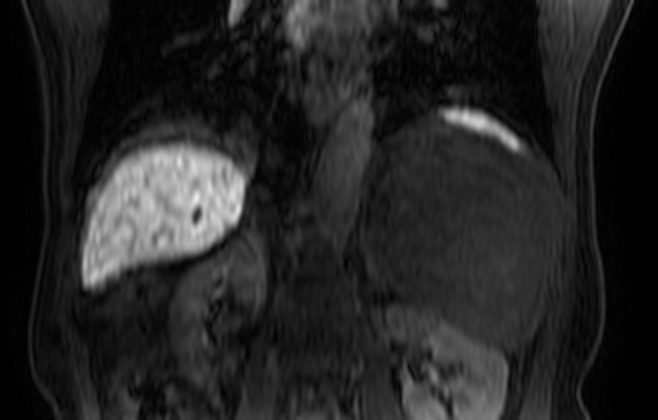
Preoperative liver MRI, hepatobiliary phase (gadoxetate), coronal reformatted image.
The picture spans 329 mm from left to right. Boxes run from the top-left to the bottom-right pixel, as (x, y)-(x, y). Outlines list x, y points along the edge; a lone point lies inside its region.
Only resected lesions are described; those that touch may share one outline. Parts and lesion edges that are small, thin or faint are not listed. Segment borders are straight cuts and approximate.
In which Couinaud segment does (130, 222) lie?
Couinaud segment VI.
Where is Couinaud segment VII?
Outline (167, 140) (198, 140) (201, 144) (210, 144) (213, 152) (224, 152) (237, 168) (249, 173) (245, 177) (247, 182) (102, 183) (108, 169) (118, 162) (117, 156) (136, 152) (137, 144) (164, 144).
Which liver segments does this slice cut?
Couinaud segments II, VI and VII.